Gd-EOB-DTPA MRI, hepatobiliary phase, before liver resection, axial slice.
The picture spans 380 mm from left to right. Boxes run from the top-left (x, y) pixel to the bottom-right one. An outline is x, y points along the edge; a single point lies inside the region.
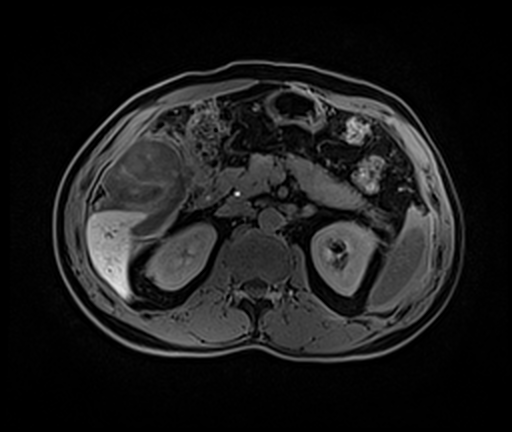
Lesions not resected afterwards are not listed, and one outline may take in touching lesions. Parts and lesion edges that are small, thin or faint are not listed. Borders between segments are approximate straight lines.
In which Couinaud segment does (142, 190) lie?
Segment 5.
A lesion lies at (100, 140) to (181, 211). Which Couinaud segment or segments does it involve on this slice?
Segment 5.
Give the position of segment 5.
Outline 152,134 165,136 179,148 191,176 189,195 179,204 175,217 161,233 88,233 86,220 90,217 94,204 102,197 102,172 116,159 126,144 137,142 140,138.
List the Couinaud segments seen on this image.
Segments 5 and 6.
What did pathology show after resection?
Hepatocellular carcinoma.